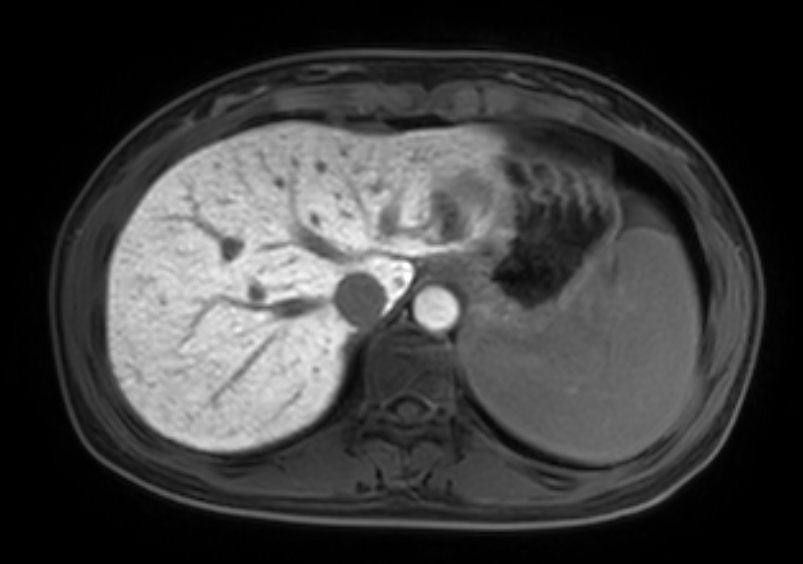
Gd-EOB-DTPA MRI, hepatobiliary phase, before liver resection, axial image.
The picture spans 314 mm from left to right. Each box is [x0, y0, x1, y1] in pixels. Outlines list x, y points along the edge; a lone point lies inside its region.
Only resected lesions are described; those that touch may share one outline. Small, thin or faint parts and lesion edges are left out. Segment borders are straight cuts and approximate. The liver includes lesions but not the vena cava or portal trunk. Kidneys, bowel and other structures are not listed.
The liver is seen at outline 291,121 365,136 481,128 499,142 497,165 506,195 484,233 459,247 411,258 412,278 395,300 390,302 377,281 356,268 340,280 331,302 348,333 341,347 337,385 314,419 288,434 244,448 197,447 151,425 120,385 108,341 112,256 138,205 167,171 216,143. The spleen occupies outline 636,230 672,239 691,278 691,357 675,403 645,441 620,450 586,453 519,432 481,392 473,358 488,347 538,347 549,339 577,308 616,283 624,238. Liver lesion: outline 467,169 480,173 496,189 496,201 471,234 444,243 429,205 430,193 442,177, lying in segment II, measuring 31 mm on this slice, hypointense relative to the liver.